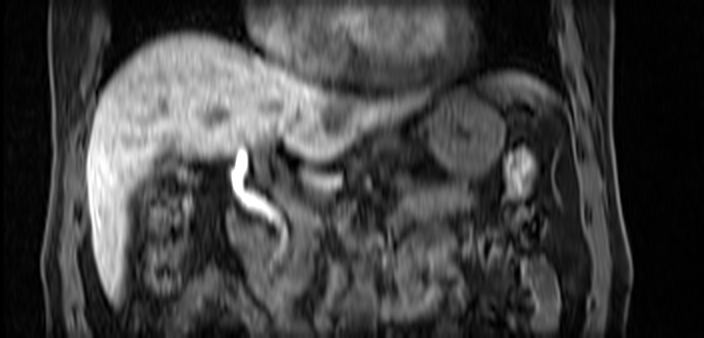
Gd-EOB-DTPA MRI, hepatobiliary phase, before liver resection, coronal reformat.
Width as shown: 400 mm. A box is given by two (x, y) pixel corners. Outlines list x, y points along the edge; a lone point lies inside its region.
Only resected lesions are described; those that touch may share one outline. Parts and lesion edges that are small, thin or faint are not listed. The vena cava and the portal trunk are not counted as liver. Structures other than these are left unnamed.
The liver lies at outline (167, 32) (212, 32) (321, 95) (421, 104) (387, 115) (386, 126) (375, 126) (328, 163) (305, 163) (282, 136) (238, 152) (195, 152) (177, 142) (159, 147) (151, 172) (127, 196) (127, 299) (113, 305) (90, 241) (92, 117) (116, 70) and outline (305, 174) (342, 174) (343, 183) (338, 189) (311, 189) (304, 183). The lesion lies at outline (327, 95) (360, 95) (369, 101) (368, 105) (361, 105) (353, 112) (350, 136) (327, 136) (322, 130) (320, 112) (328, 104), 32 mm across on this slice, darker than the surrounding parenchyma.